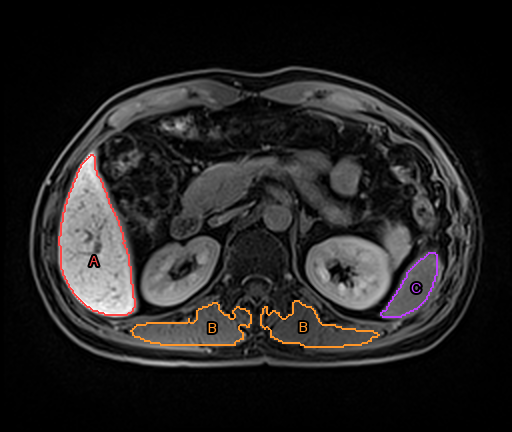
Liver MRI in the hepatobiliary phase after gadoxetic acid, axial slice, with lettered outlines.
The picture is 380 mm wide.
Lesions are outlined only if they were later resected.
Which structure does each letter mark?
A: liver
B: paraspinal muscle group (erector spinae)
C: spleen